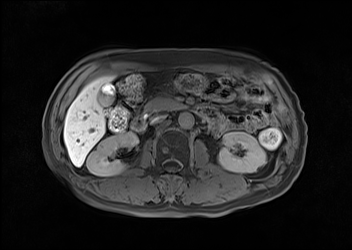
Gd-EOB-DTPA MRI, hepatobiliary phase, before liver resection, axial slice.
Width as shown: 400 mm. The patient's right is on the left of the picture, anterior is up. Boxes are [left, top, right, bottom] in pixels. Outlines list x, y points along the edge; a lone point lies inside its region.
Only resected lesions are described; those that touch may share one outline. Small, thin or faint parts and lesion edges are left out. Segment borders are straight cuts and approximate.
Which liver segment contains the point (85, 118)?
S5.
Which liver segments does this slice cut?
S4, S5 and S6.
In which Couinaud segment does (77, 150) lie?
S6.
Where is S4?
Outline 110,74 117,74 117,75 113,79 112,79 109,82 105,82 100,86 99,86 94,81 96,79 96,78 97,78 98,77 100,77 101,76 105,76 106,75 109,75.